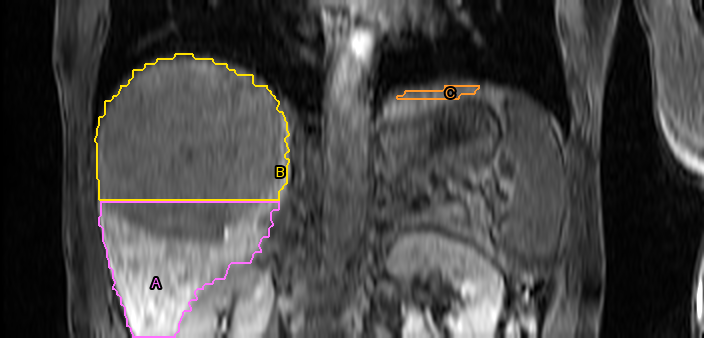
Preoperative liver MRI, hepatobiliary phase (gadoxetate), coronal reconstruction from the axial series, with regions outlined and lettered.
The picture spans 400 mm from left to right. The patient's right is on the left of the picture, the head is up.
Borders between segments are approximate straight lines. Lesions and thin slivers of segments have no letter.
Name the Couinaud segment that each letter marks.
A: segment VI
B: segment VII
C: segment II